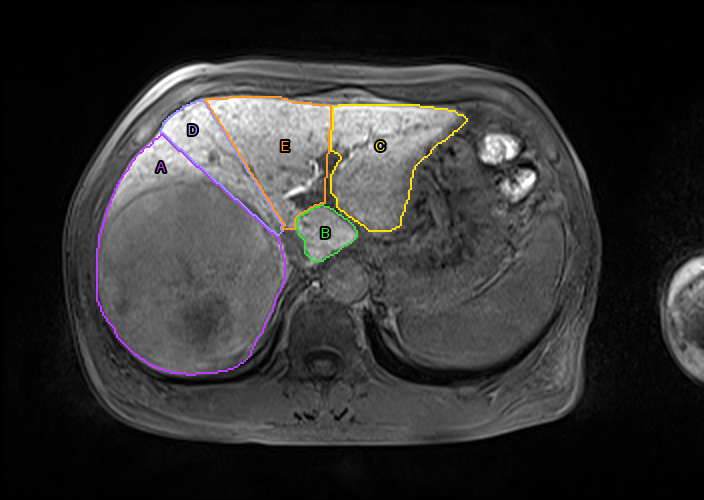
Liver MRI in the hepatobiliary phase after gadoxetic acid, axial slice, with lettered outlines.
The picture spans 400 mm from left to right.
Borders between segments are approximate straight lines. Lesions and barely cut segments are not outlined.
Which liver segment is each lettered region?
A: Couinaud segment VII
B: Couinaud segment I
C: Couinaud segment III
D: Couinaud segment VIII
E: Couinaud segment IV